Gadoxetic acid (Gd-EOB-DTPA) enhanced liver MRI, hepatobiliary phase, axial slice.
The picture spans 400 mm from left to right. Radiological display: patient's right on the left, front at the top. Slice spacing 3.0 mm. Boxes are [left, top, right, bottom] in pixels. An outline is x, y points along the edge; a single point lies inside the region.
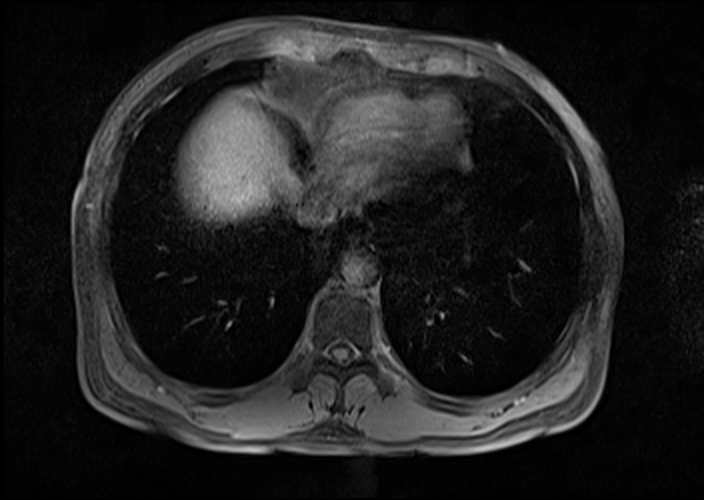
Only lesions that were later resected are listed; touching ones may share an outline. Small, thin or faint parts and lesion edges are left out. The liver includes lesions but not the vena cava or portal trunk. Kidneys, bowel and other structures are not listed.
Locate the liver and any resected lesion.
The liver occupies [182, 92, 301, 217].
No resected lesion lies on this slice.